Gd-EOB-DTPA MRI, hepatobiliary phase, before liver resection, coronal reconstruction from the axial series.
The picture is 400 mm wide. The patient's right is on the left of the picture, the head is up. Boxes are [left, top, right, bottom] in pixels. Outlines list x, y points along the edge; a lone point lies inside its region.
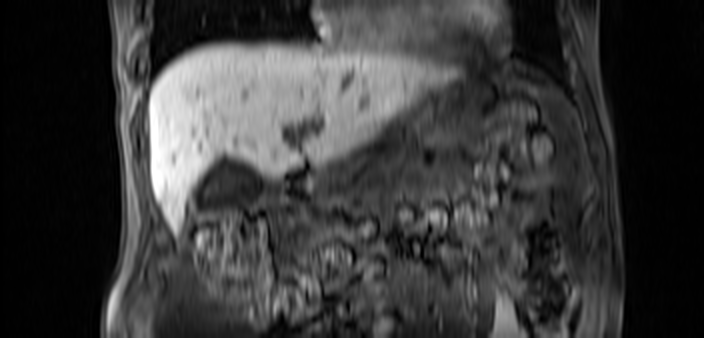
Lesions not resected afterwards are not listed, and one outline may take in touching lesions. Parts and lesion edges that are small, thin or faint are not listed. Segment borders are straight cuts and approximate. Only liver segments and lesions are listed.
Anatomy and findings:
- S2: (374, 86)
- S3: (329, 145)
- S4: (274, 85)
- S5: (178, 159)
- S8: (184, 96)
No resected lesion lies on this slice.